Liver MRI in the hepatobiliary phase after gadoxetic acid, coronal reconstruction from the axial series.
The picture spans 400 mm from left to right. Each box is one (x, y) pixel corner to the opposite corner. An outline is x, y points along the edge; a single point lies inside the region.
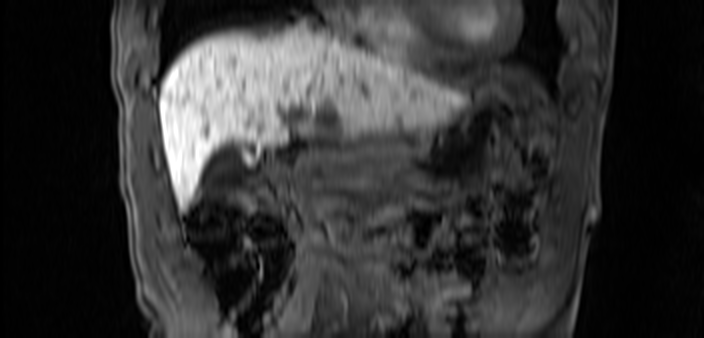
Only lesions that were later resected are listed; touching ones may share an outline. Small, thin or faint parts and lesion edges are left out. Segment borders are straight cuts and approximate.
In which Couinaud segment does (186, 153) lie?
Segment V.
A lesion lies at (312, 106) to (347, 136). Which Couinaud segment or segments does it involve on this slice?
Segment III, partly also segment II.
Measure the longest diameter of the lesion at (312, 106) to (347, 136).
About 21 mm.
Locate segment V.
(162, 132) to (223, 210).
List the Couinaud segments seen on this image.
Segments II, III, IV, V and VIII.